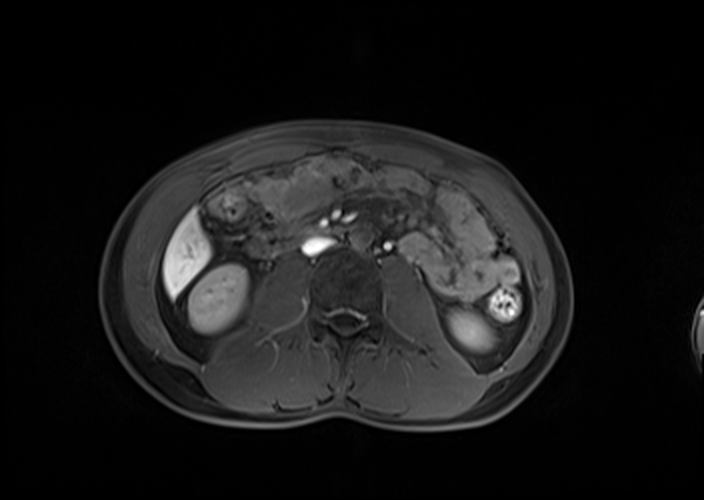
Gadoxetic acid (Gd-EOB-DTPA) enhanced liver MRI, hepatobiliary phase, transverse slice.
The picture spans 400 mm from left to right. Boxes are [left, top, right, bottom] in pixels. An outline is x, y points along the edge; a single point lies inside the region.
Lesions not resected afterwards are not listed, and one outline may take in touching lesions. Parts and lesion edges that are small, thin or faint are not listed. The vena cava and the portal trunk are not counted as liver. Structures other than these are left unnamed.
The liver lies at outline 190,208 199,210 199,225 209,238 213,257 172,303 164,287 162,264 174,230. The right back muscle group (paraspinal) lies at outline 266,344 285,344 290,348 295,344 306,354 327,352 331,358 329,393 311,405 274,403 271,407 250,407 222,397 212,387 208,379 212,364 228,358 253,356. The left back muscle group (paraspinal) is seen at outline 402,348 413,350 432,368 471,376 477,382 475,393 461,405 433,413 368,409 352,393 354,358 358,354 387,358 392,352 399,354.
No lesion that was later resected is cut by this slice.